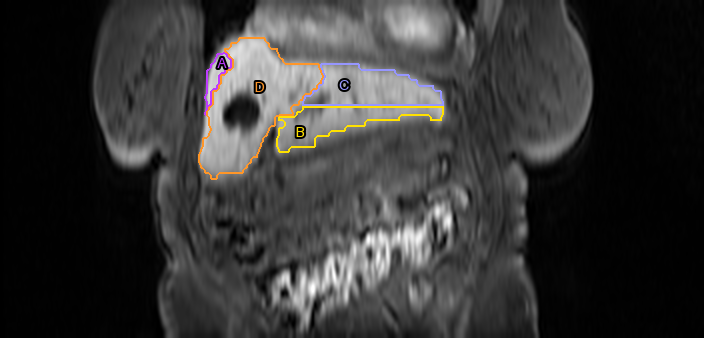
Hepatobiliary-phase MRI of the liver with Gd-EOB-DTPA, coronal reformat, with regions outlined and lettered.
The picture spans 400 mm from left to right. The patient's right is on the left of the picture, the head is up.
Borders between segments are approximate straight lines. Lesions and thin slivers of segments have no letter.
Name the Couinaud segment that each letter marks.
A: Couinaud segment VIII
B: Couinaud segment III
C: Couinaud segment II
D: Couinaud segment IV